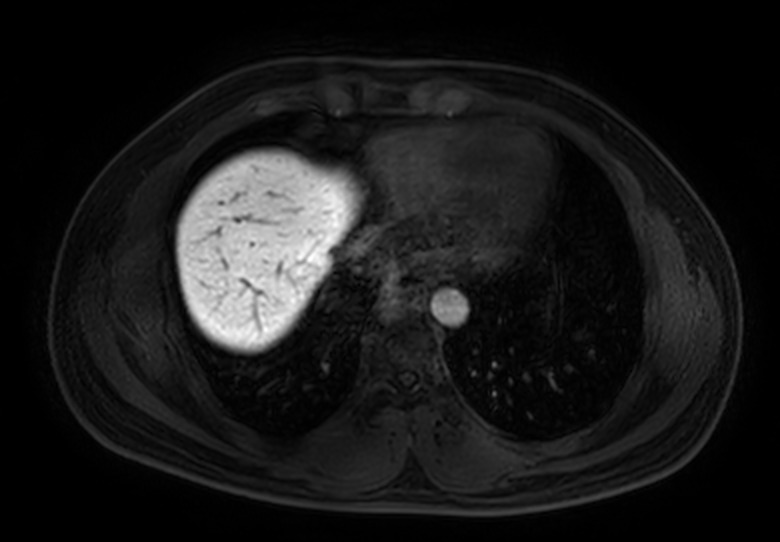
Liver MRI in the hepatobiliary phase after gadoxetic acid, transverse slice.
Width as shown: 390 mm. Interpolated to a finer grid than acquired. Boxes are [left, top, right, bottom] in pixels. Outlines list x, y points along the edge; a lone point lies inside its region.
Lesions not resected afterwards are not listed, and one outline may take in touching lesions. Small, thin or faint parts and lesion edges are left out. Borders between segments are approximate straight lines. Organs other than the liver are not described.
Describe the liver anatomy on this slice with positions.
S2 is seen at outline 322,170 345,172 355,184 357,209 353,221 343,233 338,233 326,225 324,172. S4 occupies outline 254,152 287,152 321,168 325,223 234,161. S7 is seen at outline 320,258 329,260 329,269 313,295 273,339 251,351 230,351 208,341 186,309 184,286 279,270. S8: outline 230,162 237,162 341,234 327,257 182,287 174,263 180,222 198,188.
No lesion that was later resected is cut by this slice.